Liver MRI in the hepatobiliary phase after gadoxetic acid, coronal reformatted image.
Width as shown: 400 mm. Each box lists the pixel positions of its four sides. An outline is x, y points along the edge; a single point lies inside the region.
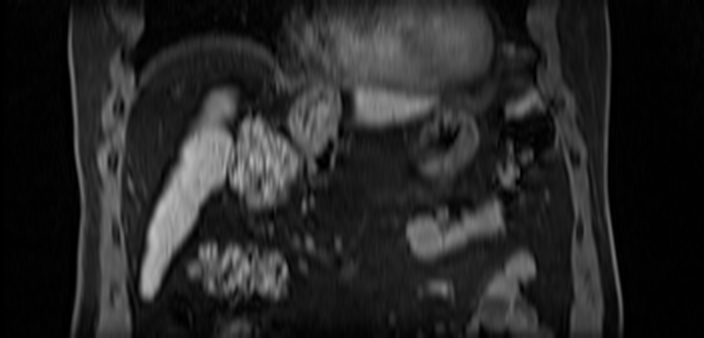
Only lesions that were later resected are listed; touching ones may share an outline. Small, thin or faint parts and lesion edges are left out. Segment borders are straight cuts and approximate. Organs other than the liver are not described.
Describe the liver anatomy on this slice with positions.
Couinaud segment II occupies outline (357, 90) (416, 90) (419, 95) (432, 95) (433, 104) (420, 115) (361, 116) (356, 104). Couinaud segment IV lies at outline (203, 116) (221, 117) (219, 122) (219, 130) (221, 132) (226, 132) (229, 137) (233, 138) (232, 147) (186, 146) (186, 143) (192, 143) (194, 138) (200, 135) (200, 122). Couinaud segment V occupies outline (185, 147) (231, 148) (225, 159) (223, 188) (209, 189) (201, 196) (193, 225) (161, 270) (155, 294) (143, 300) (140, 270) (148, 252) (150, 217) (164, 191) (174, 183) (170, 175) (182, 167). Couinaud segment VIII is seen at outline (207, 95) (232, 95) (233, 98) (229, 101) (229, 104) (234, 106) (235, 109) (221, 110) (219, 115) (206, 115) (208, 109).
No lesion that was later resected is cut by this slice.